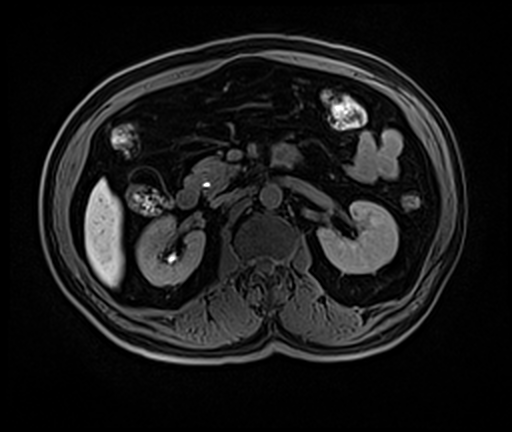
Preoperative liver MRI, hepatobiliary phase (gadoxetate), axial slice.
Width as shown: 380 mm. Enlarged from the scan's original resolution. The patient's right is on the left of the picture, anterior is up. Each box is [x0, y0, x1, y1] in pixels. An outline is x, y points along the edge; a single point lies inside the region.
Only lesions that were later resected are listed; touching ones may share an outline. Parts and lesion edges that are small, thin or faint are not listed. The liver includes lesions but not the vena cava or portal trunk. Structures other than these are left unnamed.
Findings:
- Liver: [84, 178, 123, 289]
- Right paraspinal muscle group (erector spinae): [176, 290, 259, 345]
- Left paraspinal muscle group (erector spinae): [272, 286, 361, 343]